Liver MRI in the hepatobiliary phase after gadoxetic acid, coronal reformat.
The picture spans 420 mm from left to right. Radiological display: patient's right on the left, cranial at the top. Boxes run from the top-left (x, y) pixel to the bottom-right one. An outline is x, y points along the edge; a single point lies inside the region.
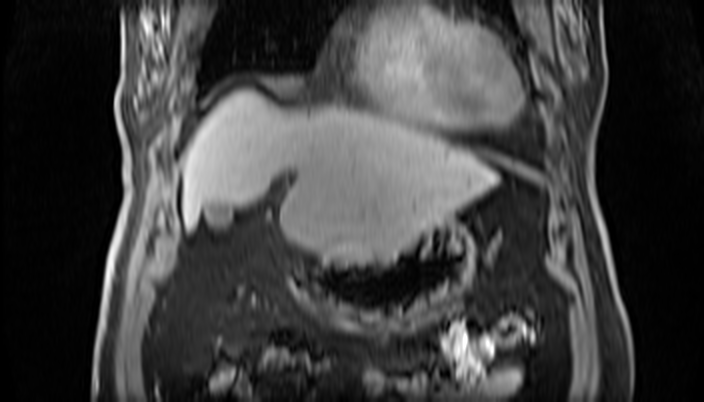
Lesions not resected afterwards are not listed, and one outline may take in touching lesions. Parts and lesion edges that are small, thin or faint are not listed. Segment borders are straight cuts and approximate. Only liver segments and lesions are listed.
Segment 2: outline 324,111 363,111 365,116 411,116 413,121 427,121 415,129 423,136 436,136 453,151 480,156 493,175 296,175 308,164 313,151 324,149 330,126 316,119. Segment 3 is seen at outline 298,176 499,179 488,195 477,195 424,235 391,245 380,255 347,260 344,255 321,255 318,250 307,250 294,240 284,239 280,207. Segment 4: outline 233,85 258,85 283,111 323,111 315,119 329,126 323,149 313,150 295,175 277,175 260,200 208,200 202,182 184,175 188,142 214,101. Segment 5 is seen at outline 184,176 187,181 200,181 199,189 207,192 205,209 199,212 194,230 185,230 182,219 184,214.
This slice passes through no resected lesion.